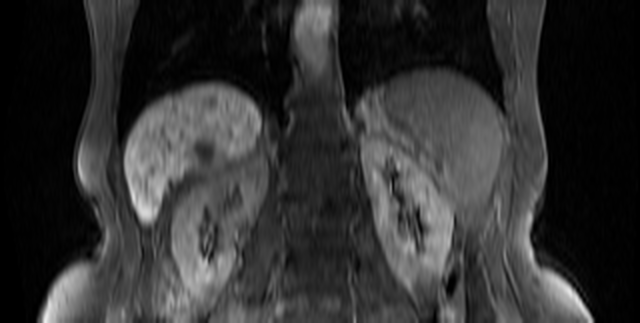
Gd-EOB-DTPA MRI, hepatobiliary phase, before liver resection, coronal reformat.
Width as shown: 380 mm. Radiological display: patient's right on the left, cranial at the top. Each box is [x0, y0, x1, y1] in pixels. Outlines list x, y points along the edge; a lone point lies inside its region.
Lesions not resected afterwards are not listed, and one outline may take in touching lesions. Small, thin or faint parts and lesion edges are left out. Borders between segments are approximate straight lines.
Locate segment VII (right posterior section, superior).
[144, 81, 257, 115].
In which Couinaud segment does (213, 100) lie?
Segment VII (right posterior section, superior).
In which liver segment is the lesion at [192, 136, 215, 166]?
Segment VI.
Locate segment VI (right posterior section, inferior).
[124, 116, 259, 221].
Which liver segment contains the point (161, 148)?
Segment VI (right posterior section, inferior).
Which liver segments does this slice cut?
Segments VI and VII.